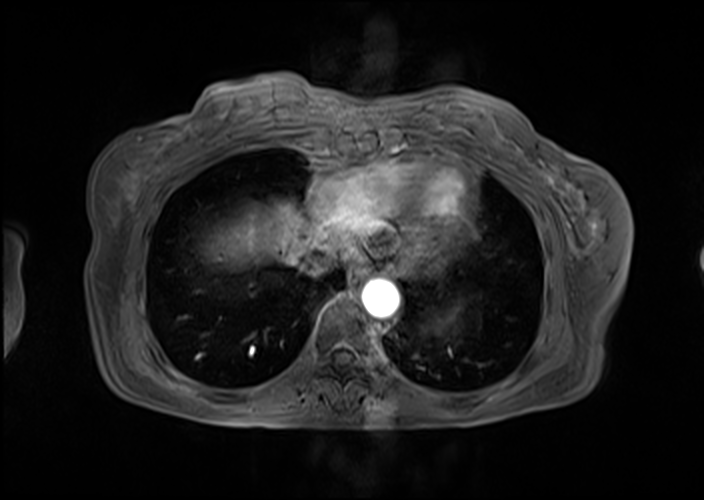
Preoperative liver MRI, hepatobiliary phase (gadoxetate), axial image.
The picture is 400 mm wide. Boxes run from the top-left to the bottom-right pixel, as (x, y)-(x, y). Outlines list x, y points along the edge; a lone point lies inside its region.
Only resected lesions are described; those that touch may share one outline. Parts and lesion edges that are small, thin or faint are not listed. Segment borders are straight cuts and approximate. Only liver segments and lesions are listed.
S4: outline (282, 204) (295, 208) (306, 222) (313, 222) (323, 230) (317, 245) (309, 253) (302, 255) (260, 215). S8 lies at outline (258, 214) (303, 256) (299, 261) (284, 261) (275, 255) (226, 257) (222, 253) (224, 236) (242, 220).
This slice passes through no resected lesion.